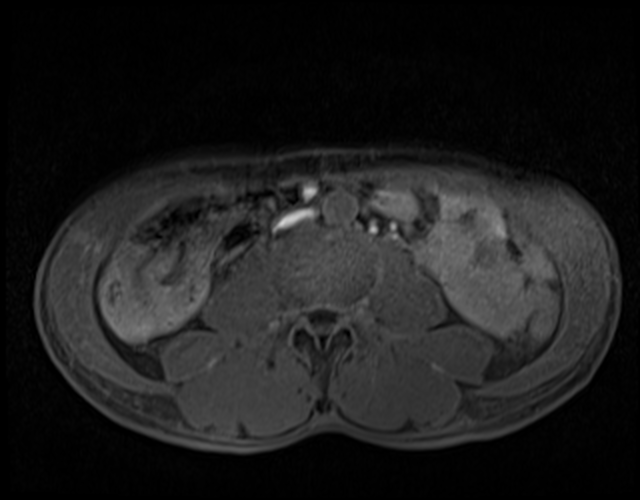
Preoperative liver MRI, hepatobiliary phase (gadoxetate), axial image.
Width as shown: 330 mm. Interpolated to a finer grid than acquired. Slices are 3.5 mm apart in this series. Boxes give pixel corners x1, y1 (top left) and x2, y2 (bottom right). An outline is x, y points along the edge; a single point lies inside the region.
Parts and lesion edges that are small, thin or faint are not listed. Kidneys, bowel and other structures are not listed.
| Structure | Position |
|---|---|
| right back muscle group (paraspinal) | outline 282,354 293,356 317,388 317,401 303,421 271,435 250,435 240,423 239,433 232,437 214,435 188,417 184,409 184,386 190,380 218,364 233,366 236,362 249,362 275,368 |
| left back muscle group (paraspinal) | outline 364,360 376,368 386,362 433,366 457,388 461,396 459,411 451,419 431,425 414,425 409,417 395,429 374,429 356,423 332,401 330,386 340,379 344,364 |